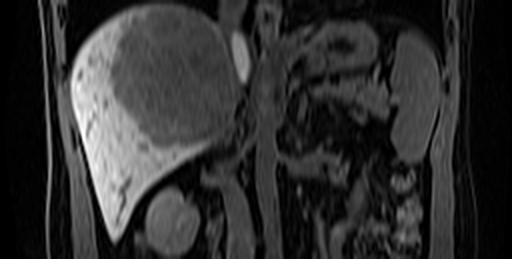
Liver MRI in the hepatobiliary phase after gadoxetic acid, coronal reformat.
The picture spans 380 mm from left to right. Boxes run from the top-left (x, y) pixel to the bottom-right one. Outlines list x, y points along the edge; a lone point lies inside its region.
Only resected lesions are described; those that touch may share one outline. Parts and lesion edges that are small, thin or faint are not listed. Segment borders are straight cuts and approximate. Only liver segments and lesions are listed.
S1 occupies outline 235,32 241,33 247,45 249,71 246,80 243,80 240,76 238,76 238,69 234,64 234,57 232,56 232,37. S6: outline 77,109 233,109 233,112 231,120 227,122 227,128 223,128 216,137 212,137 202,149 198,149 196,153 185,157 172,169 163,173 139,195 119,237 111,238 90,172 76,116. S7 lies at outline 144,0 188,4 197,12 204,12 215,25 223,43 231,49 233,67 237,69 237,99 233,108 74,108 72,78 82,45 107,20. The lesion is seen at outline 135,8 204,12 227,45 237,99 225,128 194,141 196,149 151,149 142,122 112,99 118,37 134,19, lying in S7, partly also S6, measuring 114 mm on this slice, hypointense to the surrounding liver.